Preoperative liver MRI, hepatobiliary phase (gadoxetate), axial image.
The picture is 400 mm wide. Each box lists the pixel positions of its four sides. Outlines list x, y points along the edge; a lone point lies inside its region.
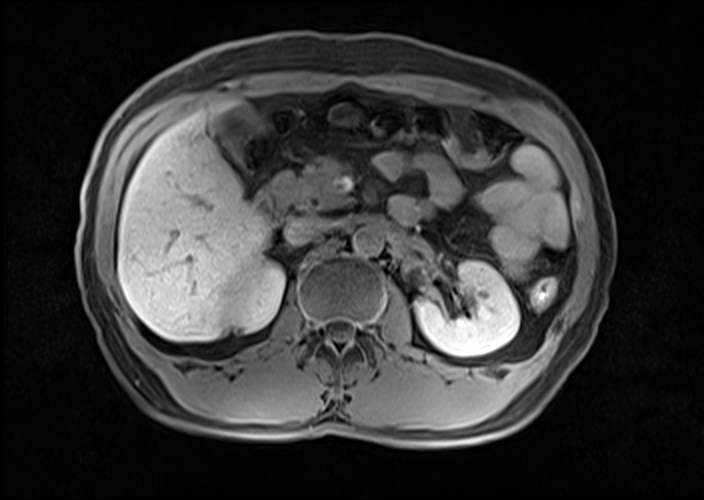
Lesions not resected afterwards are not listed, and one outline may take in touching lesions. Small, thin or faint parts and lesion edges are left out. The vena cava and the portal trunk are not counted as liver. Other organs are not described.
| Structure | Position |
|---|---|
| liver | left=118, top=108, right=265, bottom=339 |
| right back muscle group (paraspinal) | left=178, top=346, right=329, bottom=419 |
| left back muscle group (paraspinal) | left=344, top=356, right=505, bottom=423 |
This slice passes through no resected lesion.